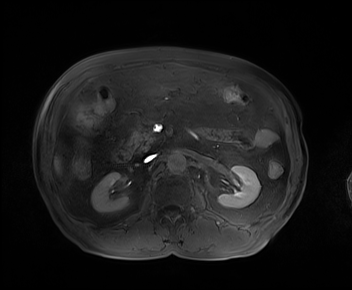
Gd-EOB-DTPA MRI, hepatobiliary phase, before liver resection, transverse slice.
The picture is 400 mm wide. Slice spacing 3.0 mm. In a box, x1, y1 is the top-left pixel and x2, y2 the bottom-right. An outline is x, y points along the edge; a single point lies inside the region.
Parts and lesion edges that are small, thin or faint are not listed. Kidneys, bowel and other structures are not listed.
The right back muscle group (paraspinal) lies at x1=99 y1=221 x2=169 y2=251. The left back muscle group (paraspinal) is seen at x1=178 y1=219 x2=249 y2=252.